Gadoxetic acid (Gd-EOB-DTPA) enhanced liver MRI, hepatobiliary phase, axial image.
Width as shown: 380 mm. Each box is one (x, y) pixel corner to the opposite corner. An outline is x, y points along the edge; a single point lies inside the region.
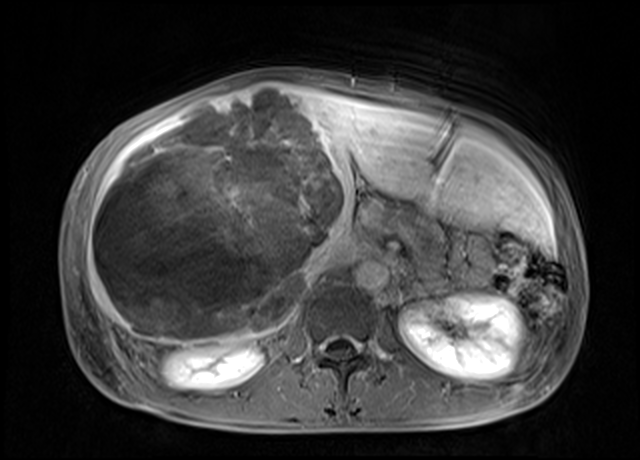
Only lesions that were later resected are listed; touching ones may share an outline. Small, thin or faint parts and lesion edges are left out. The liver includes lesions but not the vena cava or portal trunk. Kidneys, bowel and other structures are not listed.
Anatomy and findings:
- Liver: (88, 82) to (559, 345)
- Right back muscle group (paraspinal): (281, 399)
- Left back muscle group (paraspinal): (398, 396)
- Focal liver lesion: (92, 86) to (343, 341); longest diameter 170 mm here; darker than the surrounding parenchyma